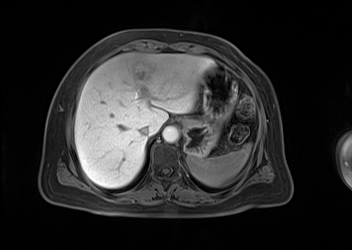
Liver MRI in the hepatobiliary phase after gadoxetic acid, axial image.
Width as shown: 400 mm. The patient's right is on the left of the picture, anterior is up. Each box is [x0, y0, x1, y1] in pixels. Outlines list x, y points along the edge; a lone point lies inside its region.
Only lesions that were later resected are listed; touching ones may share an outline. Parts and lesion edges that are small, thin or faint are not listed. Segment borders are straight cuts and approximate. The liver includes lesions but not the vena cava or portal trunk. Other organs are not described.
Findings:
- Liver: [75, 52, 215, 189]
- Spleen: outline 247,146 248,146 248,153 243,165 234,174 229,175 222,181 216,183 205,182 188,165 189,157 200,159 218,158 222,157 223,155 234,153 235,151 242,150
- Focal liver lesion: [132, 62, 150, 81]; in segment IV, partly also segment II; 26 mm across on this slice